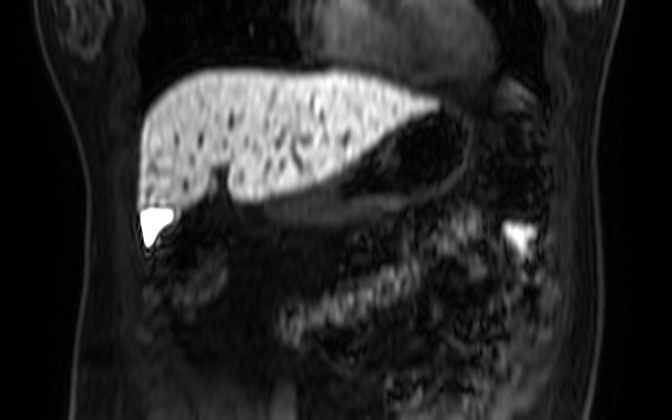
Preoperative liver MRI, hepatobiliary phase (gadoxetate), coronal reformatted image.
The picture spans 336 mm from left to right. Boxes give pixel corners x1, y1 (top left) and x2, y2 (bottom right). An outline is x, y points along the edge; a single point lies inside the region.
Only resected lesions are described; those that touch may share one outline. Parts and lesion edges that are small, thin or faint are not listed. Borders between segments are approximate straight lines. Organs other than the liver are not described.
On this slice:
- Segment II: outline 315,72 366,72 409,92 434,96 441,101 437,105 439,110 413,115 392,131 272,131 294,98 294,76 312,76
- Segment III: outline 267,132 387,134 324,179 317,179 306,187 275,191 258,199 239,199 228,186 230,168
- Segment IV: outline 201,72 276,72 279,76 293,76 293,98 276,127 257,139 230,167 225,163 217,169 211,186 196,203 185,203 182,207 137,207 142,182 140,169 144,166 144,125 171,88
No lesion that was later resected is cut by this slice.